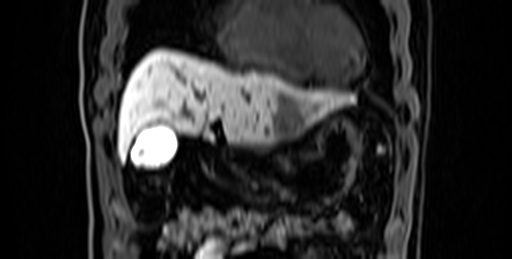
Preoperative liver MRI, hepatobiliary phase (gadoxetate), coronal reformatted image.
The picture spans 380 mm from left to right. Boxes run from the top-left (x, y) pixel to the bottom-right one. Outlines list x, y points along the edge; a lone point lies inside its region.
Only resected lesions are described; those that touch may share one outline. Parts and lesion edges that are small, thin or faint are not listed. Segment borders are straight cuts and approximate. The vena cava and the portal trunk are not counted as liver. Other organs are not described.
The liver occupies outline 154,49 189,53 197,61 223,65 237,77 246,69 267,69 305,89 348,89 357,94 359,104 335,108 294,141 276,137 276,145 229,145 220,120 211,122 212,137 189,137 172,124 149,124 133,134 123,165 118,156 120,106 130,74. Focal liver lesion: outline 271,89 280,89 292,97 299,106 299,116 305,124 299,126 303,132 294,141 283,141 281,137 276,136 274,114 278,112 278,106 282,102 278,99 278,94 271,92, in S3 with extension into S2, measuring 42 mm on this slice, darker than the surrounding parenchyma.